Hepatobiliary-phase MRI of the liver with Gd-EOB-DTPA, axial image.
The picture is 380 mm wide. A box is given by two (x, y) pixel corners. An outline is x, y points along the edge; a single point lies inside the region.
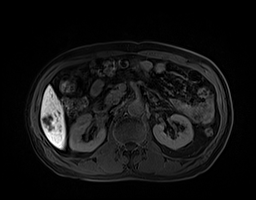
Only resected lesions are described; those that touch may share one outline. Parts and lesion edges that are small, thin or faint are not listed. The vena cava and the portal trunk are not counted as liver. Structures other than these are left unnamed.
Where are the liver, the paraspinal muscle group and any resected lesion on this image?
The liver lies at (41, 86)-(64, 148). The right paraspinal muscle group lies at (79, 153)-(127, 174). The left paraspinal muscle group is seen at (134, 151)-(180, 173). Lesion: (42, 114)-(54, 131), 27 mm across on this slice, hypointense relative to the liver.